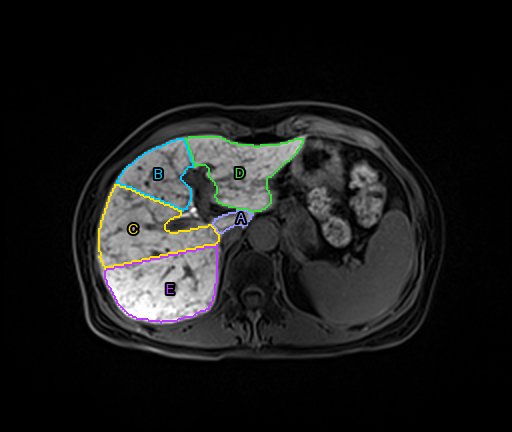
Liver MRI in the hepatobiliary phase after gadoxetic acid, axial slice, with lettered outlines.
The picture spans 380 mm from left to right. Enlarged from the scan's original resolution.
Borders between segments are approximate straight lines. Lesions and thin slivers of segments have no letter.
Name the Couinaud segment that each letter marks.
A: S1
B: S4
C: S5
D: S3
E: S6